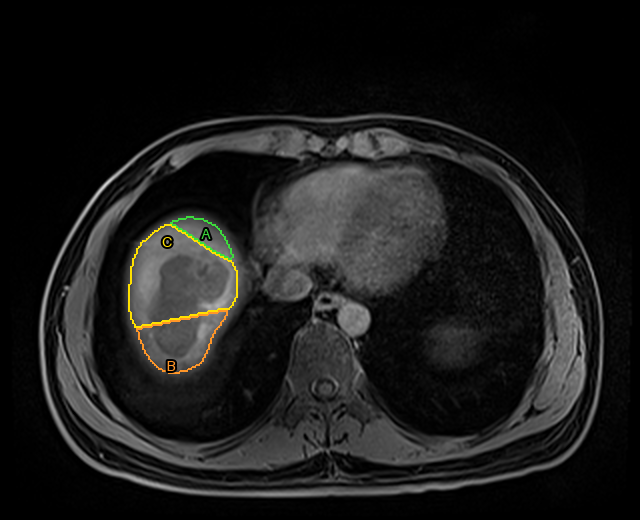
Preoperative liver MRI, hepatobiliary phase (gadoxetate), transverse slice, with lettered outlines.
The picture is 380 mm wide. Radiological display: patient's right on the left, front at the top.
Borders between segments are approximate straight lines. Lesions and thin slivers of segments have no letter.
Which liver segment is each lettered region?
A: segment IV
B: segment VII
C: segment VIII